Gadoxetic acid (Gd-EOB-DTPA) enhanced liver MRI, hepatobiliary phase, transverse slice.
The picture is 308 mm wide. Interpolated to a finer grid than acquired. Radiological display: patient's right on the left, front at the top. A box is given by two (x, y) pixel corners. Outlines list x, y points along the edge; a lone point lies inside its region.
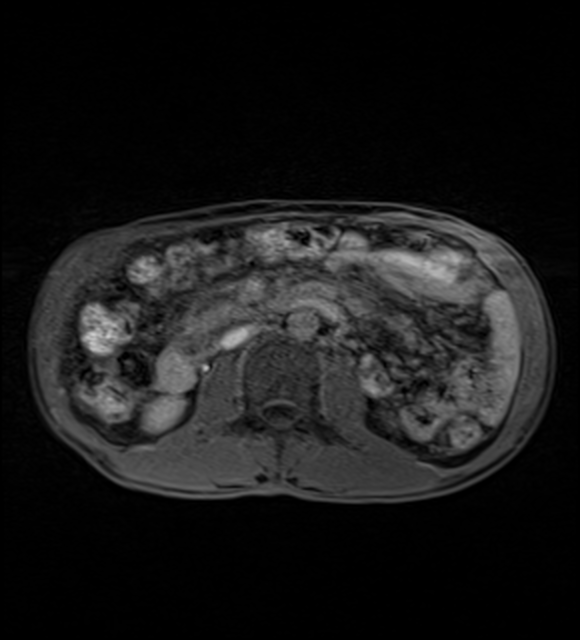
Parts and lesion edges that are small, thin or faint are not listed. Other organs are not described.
The right paraspinal muscle group (erector spinae) lies at (227, 461). The left paraspinal muscle group (erector spinae) lies at (337, 468).